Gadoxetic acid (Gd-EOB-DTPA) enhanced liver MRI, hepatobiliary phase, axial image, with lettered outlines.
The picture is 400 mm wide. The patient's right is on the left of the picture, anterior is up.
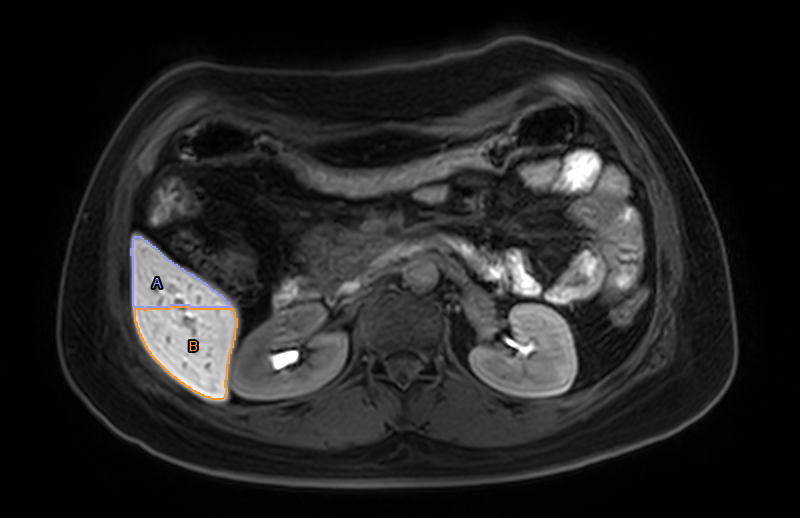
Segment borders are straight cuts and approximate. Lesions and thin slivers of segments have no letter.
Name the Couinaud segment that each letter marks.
A: segment V (right anterior section, inferior)
B: segment VI (right posterior section, inferior)